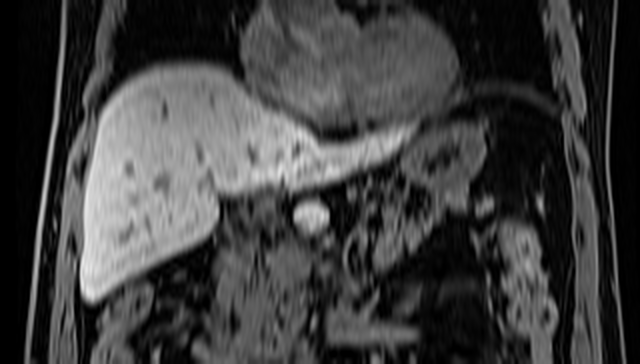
Hepatobiliary-phase MRI of the liver with Gd-EOB-DTPA, coronal reconstruction from the axial series.
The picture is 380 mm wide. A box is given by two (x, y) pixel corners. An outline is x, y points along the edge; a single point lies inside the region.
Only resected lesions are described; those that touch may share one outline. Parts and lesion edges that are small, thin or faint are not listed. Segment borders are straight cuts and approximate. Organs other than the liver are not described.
S1 lies at outline (301, 202) (320, 202) (327, 213) (325, 226) (319, 226) (316, 232) (305, 232) (302, 226) (298, 226) (294, 213). S2 is seen at outline (297, 126) (317, 142) (333, 142) (335, 147) (340, 142) (358, 142) (360, 137) (385, 131) (387, 126) (412, 126) (413, 130) (384, 161) (361, 166) (342, 181) (284, 181) (284, 163) (294, 145). S3: outline (284, 182) (327, 182) (327, 185) (326, 186) (307, 186) (304, 191) (287, 191) (284, 185). S4 occupies outline (199, 65) (228, 71) (247, 96) (293, 122) (293, 145) (278, 186) (257, 186) (254, 191) (215, 197) (204, 170) (202, 117) (192, 94) (192, 77). S5 is seen at outline (84, 207) (217, 207) (217, 216) (211, 231) (200, 242) (193, 242) (180, 252) (171, 252) (160, 262) (143, 267) (140, 272) (131, 272) (91, 302) (80, 286). S8 is seen at outline (163, 61) (199, 62) (191, 77) (191, 94) (201, 117) (203, 170) (217, 206) (84, 206) (104, 107) (125, 81) (130, 81) (139, 71) (160, 66).
No lesion that was later resected is cut by this slice.